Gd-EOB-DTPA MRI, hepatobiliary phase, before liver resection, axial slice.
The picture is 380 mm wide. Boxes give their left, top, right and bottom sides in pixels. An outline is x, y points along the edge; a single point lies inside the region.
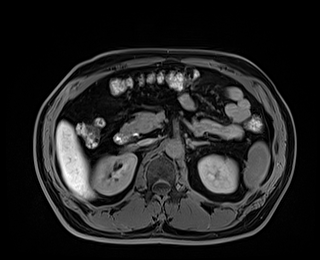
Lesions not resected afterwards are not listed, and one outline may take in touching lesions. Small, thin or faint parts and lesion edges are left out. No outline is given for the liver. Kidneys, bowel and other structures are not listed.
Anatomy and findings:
- Spleen: left=245, top=143, right=268, bottom=185
- Right paraspinal musculature: left=91, top=197, right=159, bottom=229
- Left paraspinal musculature: left=165, top=198, right=234, bottom=230